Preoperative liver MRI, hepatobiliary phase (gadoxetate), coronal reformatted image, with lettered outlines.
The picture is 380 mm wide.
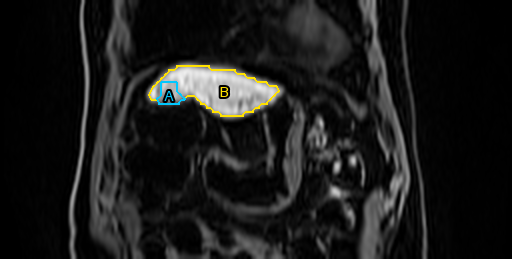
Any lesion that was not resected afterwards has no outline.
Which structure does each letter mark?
A: liver lesion (later resected)
B: liver